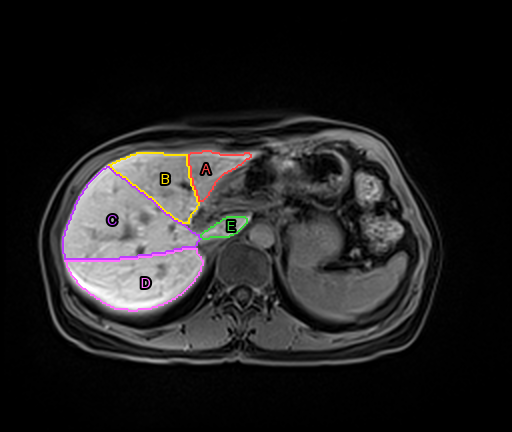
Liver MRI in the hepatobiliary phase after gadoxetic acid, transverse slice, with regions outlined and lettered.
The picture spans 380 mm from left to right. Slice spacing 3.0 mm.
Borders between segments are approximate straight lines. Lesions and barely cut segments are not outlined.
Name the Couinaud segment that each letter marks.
A: Couinaud segment III
B: Couinaud segment IV
C: Couinaud segment VIII
D: Couinaud segment VII
E: Couinaud segment I